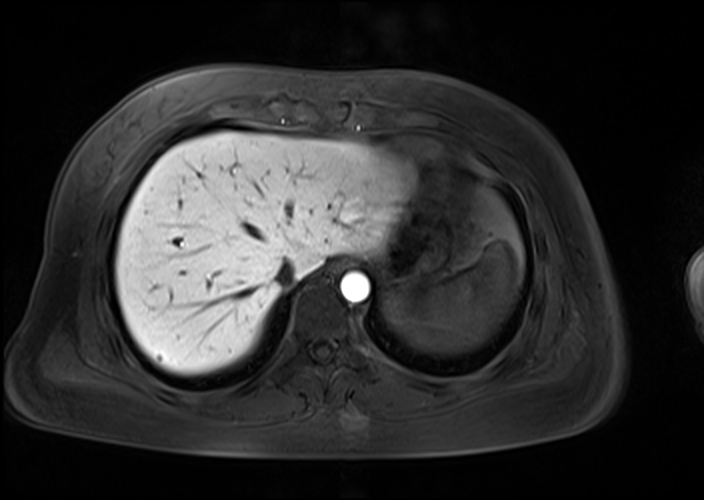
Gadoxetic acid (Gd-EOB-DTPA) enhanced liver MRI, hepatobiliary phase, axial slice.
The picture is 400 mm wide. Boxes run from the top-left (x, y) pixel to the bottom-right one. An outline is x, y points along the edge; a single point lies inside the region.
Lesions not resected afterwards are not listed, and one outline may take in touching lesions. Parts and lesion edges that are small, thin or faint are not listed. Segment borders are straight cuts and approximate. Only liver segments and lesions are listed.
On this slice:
- Segment I: (288, 246) to (323, 277)
- Segment II: (288, 140) to (413, 257)
- Segment IV: outline 210,132 275,136 287,140 287,253 176,147 180,142 189,142
- Segment VII: outline 268,278 273,278 279,289 263,314 253,343 233,361 213,369 193,373 164,369 144,351 126,319 126,314 201,298
- Segment VIII: outline 170,148 177,148 189,158 287,255 283,256 273,277 145,311 124,313 116,293 120,226 140,180
No lesion that was later resected is cut by this slice.